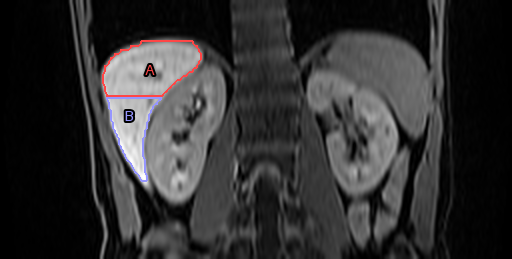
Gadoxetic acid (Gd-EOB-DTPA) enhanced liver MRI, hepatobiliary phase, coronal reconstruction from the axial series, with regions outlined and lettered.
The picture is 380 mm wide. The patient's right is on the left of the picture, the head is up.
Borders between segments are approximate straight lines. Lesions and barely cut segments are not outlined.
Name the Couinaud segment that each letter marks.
A: segment VII
B: segment VI